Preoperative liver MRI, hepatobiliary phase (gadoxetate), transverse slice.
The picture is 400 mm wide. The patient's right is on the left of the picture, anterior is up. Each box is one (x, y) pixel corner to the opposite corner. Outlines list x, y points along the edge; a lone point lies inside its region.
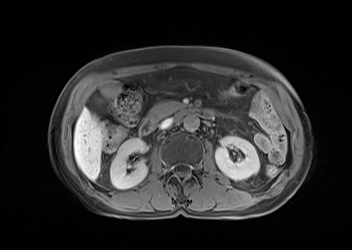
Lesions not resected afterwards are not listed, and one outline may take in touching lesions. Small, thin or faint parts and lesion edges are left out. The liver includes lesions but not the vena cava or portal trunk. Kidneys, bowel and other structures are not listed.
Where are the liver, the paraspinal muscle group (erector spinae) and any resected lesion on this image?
The liver is seen at outline 84,109 89,112 100,127 100,163 99,171 94,181 92,181 79,166 75,154 75,130. Right paraspinal muscle group (erector spinae): outline 154,181 161,182 164,187 166,185 171,185 175,188 176,194 171,200 172,206 170,208 142,211 121,207 112,200 112,196 115,194 137,192. The left paraspinal muscle group (erector spinae) lies at outline 203,179 212,180 223,187 226,191 235,191 246,194 249,196 249,200 246,204 234,208 212,208 207,210 192,209 189,207 191,201 185,194 184,189 187,186 197,183 200,185.